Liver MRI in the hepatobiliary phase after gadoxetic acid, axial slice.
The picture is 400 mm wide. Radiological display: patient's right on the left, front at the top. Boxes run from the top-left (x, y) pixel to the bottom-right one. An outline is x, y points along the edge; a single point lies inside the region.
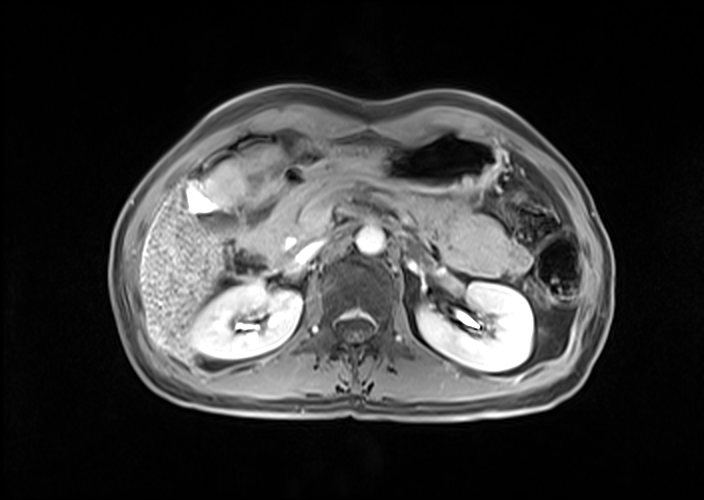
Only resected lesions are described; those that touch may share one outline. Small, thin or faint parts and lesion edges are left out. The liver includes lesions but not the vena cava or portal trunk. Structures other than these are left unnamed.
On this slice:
- Liver: outline 172,190 187,202 189,215 196,226 223,238 223,259 219,269 207,284 207,293 191,310 187,322 185,353 164,347 150,335 140,293 144,234 and outline 258,142 283,144 283,175 258,191 255,197 246,199 241,207 208,201 200,190 210,170 218,162 229,160
- Right paraspinal muscle group (erector spinae): outline 300,356 313,356 316,364 341,362 349,376 347,385 338,385 333,395 252,395 222,385 224,376 259,370 272,362
- Left paraspinal muscle group (erector spinae): outline 368,360 383,362 388,372 394,369 396,362 429,362 447,368 458,376 469,376 470,380 491,382 493,387 469,397 374,399 372,390 364,391 358,381 358,368
- Focal liver lesion: outline 258,142 283,144 283,175 258,191 255,197 244,199 241,207 208,201 200,190 210,170; longest diameter 54 mm here